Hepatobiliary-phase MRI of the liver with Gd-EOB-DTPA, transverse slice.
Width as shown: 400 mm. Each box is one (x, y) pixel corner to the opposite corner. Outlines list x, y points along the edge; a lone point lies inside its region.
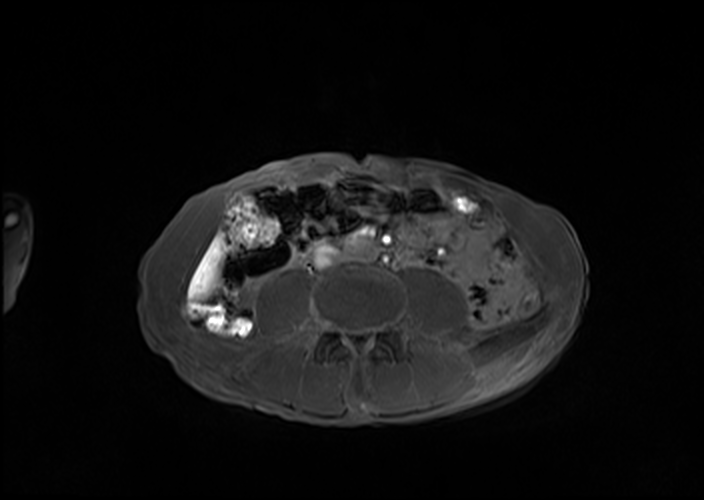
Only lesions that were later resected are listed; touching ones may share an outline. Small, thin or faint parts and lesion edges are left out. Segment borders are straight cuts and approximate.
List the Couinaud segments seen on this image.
Segment VI.